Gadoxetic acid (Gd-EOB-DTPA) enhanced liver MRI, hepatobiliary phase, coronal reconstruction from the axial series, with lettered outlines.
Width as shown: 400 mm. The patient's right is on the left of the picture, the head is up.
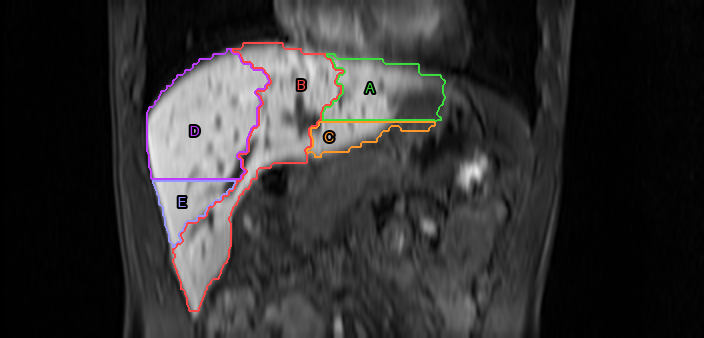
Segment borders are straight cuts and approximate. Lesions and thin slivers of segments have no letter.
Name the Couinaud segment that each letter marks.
A: S2
B: S4
C: S3
D: S8
E: S5